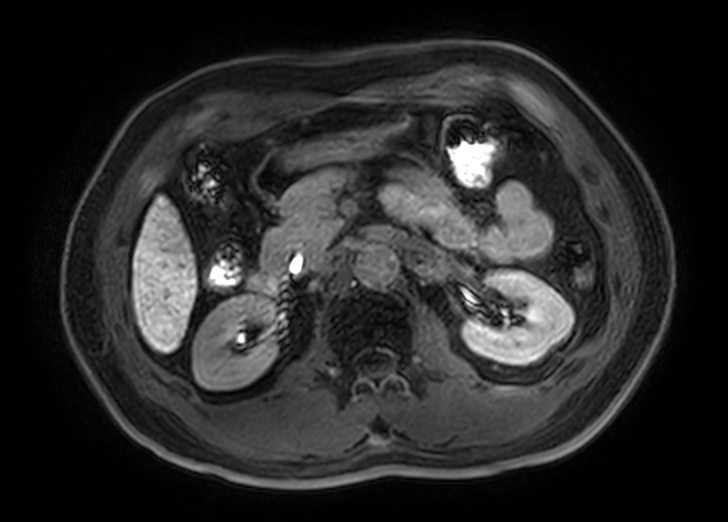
Liver MRI in the hepatobiliary phase after gadoxetic acid, transverse slice.
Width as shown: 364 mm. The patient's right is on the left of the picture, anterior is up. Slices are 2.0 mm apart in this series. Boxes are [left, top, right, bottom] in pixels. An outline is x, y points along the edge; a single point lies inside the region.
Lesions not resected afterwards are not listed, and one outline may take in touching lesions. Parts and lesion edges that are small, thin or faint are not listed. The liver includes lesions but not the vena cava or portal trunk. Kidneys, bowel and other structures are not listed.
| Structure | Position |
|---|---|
| liver | [134, 198, 195, 351] |
| right paraspinal muscle group | [206, 392, 371, 459] |
| left paraspinal muscle group | [382, 382, 535, 445] |